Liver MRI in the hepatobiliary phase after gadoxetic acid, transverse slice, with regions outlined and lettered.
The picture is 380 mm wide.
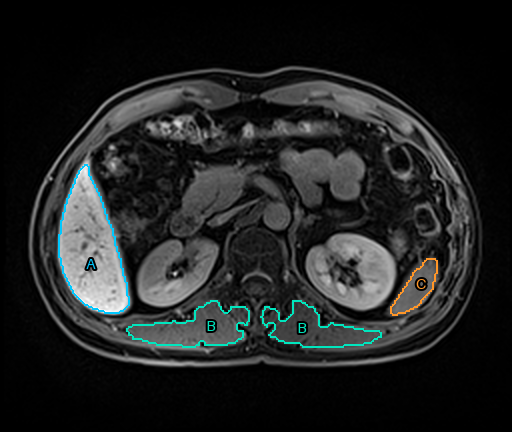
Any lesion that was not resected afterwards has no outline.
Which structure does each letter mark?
A: liver
B: paraspinal muscle group (erector spinae)
C: spleen